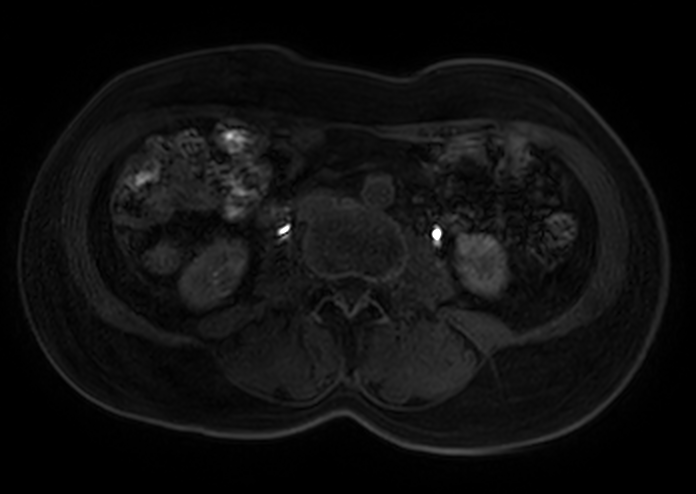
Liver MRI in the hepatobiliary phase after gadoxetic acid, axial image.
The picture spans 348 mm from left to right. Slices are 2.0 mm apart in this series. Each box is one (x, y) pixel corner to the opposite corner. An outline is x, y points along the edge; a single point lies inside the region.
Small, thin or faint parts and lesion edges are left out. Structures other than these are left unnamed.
The right paraspinal muscle group is seen at (222, 312) to (335, 397). The left paraspinal muscle group lies at (360, 318) to (475, 401).